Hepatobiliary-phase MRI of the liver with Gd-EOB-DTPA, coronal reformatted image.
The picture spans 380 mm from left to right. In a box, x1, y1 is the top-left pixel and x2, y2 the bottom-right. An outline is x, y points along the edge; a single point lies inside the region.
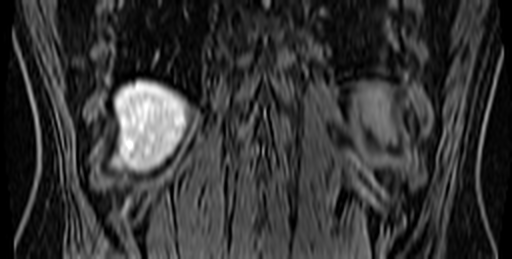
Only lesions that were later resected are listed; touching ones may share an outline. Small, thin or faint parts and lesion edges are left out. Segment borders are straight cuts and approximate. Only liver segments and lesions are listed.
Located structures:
- Segment 6: outline 118,97 176,97 183,102 185,124 171,152 166,153 156,165 151,165 148,169 131,169 128,165 114,164 120,152 122,132 116,108
- Segment 7: outline 139,81 148,81 151,85 158,85 161,89 166,89 169,93 172,93 173,96 118,96 127,85 136,85
This slice passes through no resected lesion.